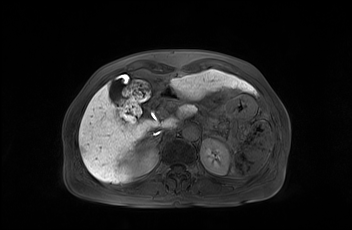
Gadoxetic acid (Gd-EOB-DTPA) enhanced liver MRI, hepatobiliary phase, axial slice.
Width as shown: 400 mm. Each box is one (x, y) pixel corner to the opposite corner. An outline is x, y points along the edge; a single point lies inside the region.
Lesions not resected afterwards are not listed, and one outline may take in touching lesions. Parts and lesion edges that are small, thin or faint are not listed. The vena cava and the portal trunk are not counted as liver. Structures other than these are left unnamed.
{"liver": "outline 108,83 108,96 114,105 116,115 122,122 139,124 146,119 157,120 157,123 153,124 119,160 118,168 124,174 125,180 117,183 101,181 96,178 87,168 79,145 79,127 85,112 93,97 and box (161, 117) to (177, 127) and box (169, 69) to (256, 99) and box (177, 104) to (197, 114)", "spleen": "(234, 122) to (269, 172)", "right paraspinal musculature": "(150, 188)", "left paraspinal musculature": "(204, 185)", "focal liver lesion": "(80, 146) to (85, 152); longest diameter 8 mm here; hypointense relative to the liver"}